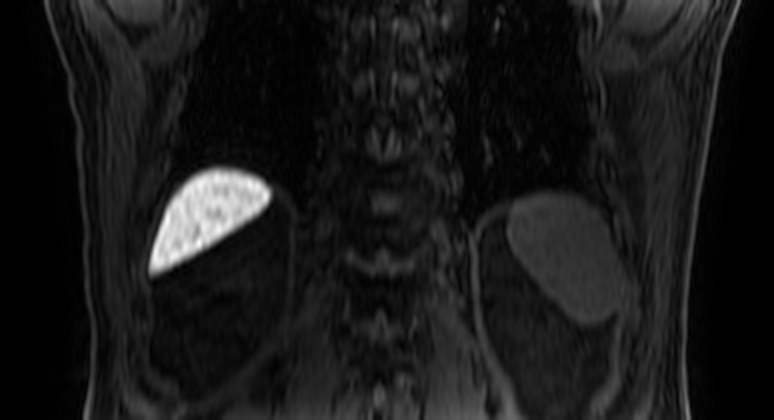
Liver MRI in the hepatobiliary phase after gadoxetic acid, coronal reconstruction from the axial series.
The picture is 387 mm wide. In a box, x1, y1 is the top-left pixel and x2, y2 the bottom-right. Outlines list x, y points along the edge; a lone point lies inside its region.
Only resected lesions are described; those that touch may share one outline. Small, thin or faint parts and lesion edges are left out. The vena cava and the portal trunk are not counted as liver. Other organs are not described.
Findings:
- Liver: outline 209,168 240,168 258,176 269,189 261,206 186,259 172,267 149,271 152,241 164,213 186,185
- Spleen: x1=506 y1=192 x2=619 y2=323